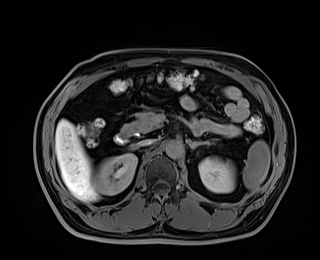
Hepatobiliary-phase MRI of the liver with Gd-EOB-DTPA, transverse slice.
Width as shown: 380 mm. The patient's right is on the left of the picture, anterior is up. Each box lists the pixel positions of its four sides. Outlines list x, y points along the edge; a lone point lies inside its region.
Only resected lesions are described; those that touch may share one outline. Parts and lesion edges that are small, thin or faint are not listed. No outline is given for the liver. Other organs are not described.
The spleen lies at outline (257, 142) (263, 143) (267, 148) (268, 162) (261, 182) (256, 186) (248, 187) (245, 184) (244, 173) (251, 148). The right paraspinal musculature lies at outline (137, 198) (144, 199) (145, 208) (148, 208) (154, 203) (157, 203) (159, 206) (157, 216) (152, 216) (153, 222) (147, 226) (130, 229) (107, 228) (93, 221) (92, 217) (95, 214) (109, 213) (108, 214) (111, 216). Left paraspinal musculature: outline (185, 198) (195, 202) (210, 215) (216, 210) (229, 210) (234, 214) (234, 218) (223, 226) (203, 230) (172, 225) (171, 219) (166, 212) (166, 206) (169, 203) (178, 206) (181, 200).